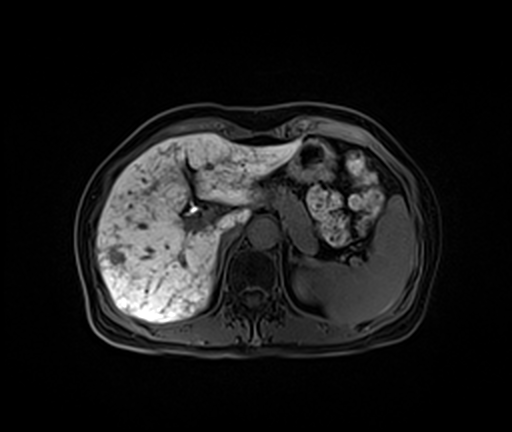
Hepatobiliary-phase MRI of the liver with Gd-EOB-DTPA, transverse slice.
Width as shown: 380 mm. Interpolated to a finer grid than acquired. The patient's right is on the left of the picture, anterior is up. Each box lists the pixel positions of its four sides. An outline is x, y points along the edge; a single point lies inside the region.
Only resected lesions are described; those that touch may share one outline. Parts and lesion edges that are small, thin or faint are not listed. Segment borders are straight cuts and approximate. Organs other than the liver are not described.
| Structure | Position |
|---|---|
| segment 1 | left=216, top=208, right=249, bottom=231 |
| segment 3 | left=184, top=134, right=299, bottom=205 |
| segment 4 | outline (182, 136) (187, 157) (183, 160) (181, 175) (187, 184) (187, 197) (181, 207) (166, 203) (120, 179) (120, 174) (146, 150) (166, 140) |
| segment 5 | outline (118, 178) (166, 204) (179, 208) (177, 217) (186, 234) (217, 230) (217, 247) (104, 269) (98, 249) (98, 224) |
| segment 6 | outline (208, 248) (215, 248) (215, 257) (209, 270) (211, 287) (205, 305) (191, 315) (179, 319) (148, 321) (124, 311) (116, 305) (102, 275) (104, 270) |
| liver lesion | left=108, top=246, right=125, bottom=265; in segment 5; 16 mm across on this slice; hypointense to the surrounding liver |